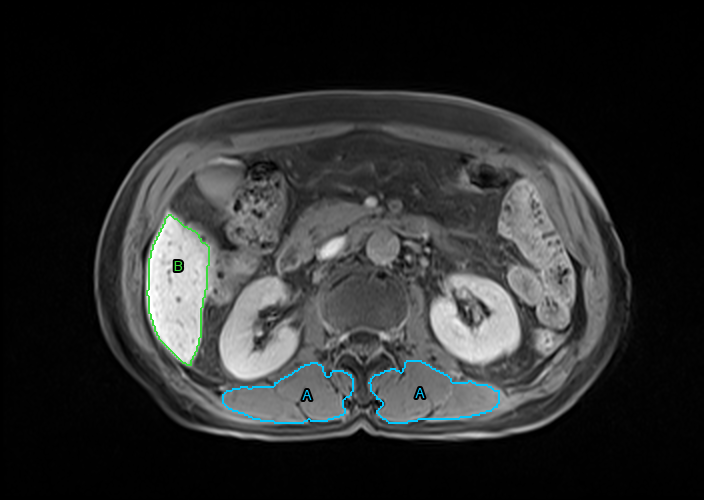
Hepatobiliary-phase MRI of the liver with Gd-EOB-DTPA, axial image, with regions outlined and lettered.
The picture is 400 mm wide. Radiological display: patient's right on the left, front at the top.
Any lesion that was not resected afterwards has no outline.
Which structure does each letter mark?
A: back muscle group (paraspinal)
B: liver